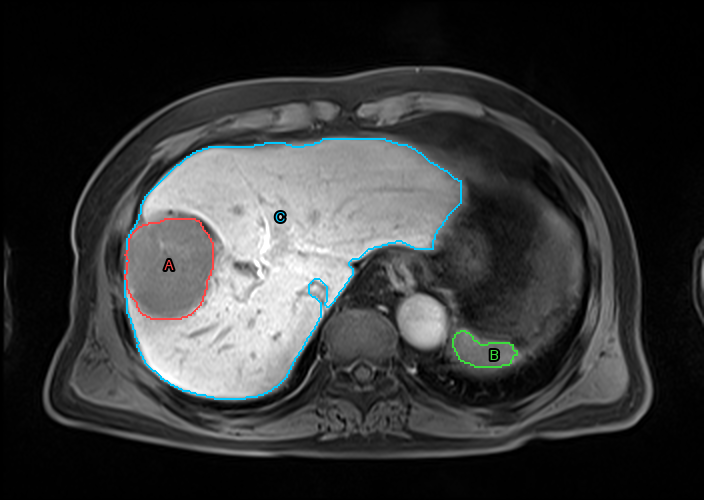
Hepatobiliary-phase MRI of the liver with Gd-EOB-DTPA, axial slice, with lettered outlines.
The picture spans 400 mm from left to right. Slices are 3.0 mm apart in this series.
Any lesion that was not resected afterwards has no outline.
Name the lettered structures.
A: hepatic lesion (later resected)
B: spleen
C: liver